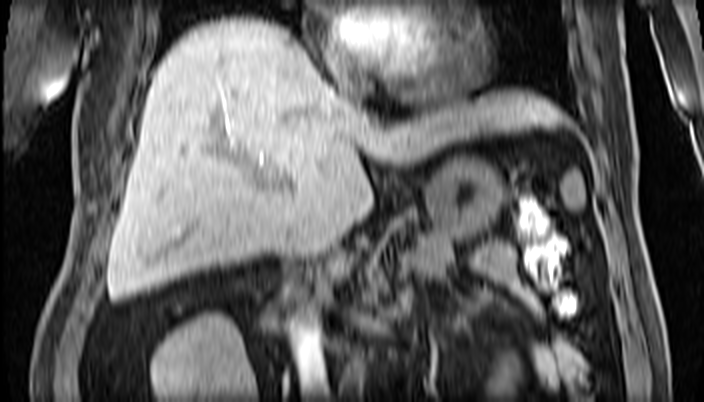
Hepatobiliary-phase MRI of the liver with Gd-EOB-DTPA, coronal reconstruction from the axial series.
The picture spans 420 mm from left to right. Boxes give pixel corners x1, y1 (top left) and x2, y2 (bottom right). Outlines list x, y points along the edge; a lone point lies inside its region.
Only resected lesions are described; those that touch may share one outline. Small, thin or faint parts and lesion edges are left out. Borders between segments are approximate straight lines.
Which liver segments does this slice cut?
Segments I, II, IV, V and VIII.
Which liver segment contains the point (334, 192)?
Segment I.
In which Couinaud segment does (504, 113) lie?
Segment II.
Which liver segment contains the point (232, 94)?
Segment VIII.